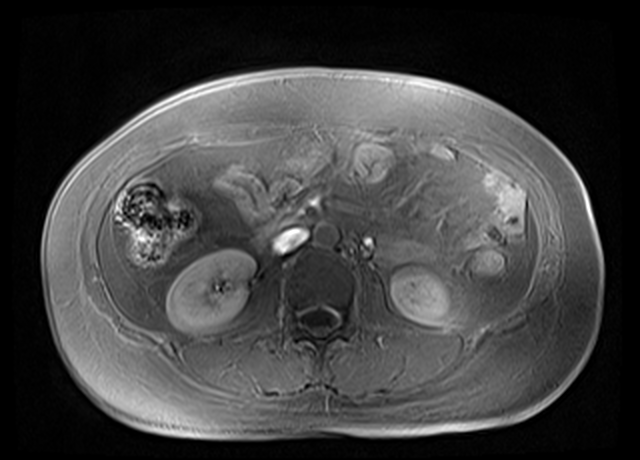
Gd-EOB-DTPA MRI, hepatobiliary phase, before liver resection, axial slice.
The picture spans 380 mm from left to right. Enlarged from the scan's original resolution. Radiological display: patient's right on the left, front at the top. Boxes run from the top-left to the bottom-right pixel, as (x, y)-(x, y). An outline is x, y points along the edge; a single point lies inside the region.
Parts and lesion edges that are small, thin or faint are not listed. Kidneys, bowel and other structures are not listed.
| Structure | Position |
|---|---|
| right back muscle group (paraspinal) | outline (190, 344) (269, 348) (282, 354) (297, 352) (311, 364) (313, 375) (307, 385) (289, 393) (270, 391) (262, 395) (258, 391) (251, 395) (236, 395) (225, 387) (210, 385) (194, 373) (182, 359) (182, 348) |
| left back muscle group (paraspinal) | outline (434, 332) (453, 334) (461, 345) (441, 373) (411, 389) (385, 393) (366, 391) (359, 399) (352, 399) (344, 395) (330, 377) (330, 356) (340, 350) (361, 348) (372, 340) (387, 346) (388, 338) (413, 338) |